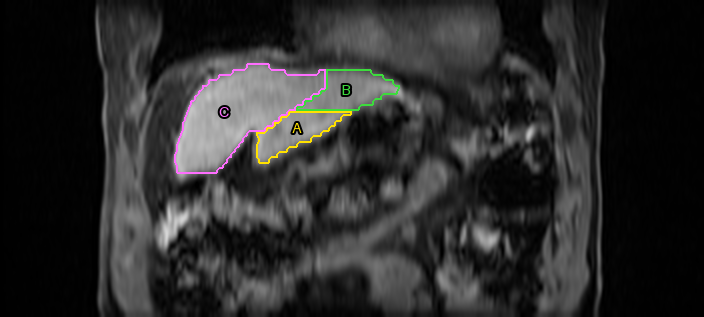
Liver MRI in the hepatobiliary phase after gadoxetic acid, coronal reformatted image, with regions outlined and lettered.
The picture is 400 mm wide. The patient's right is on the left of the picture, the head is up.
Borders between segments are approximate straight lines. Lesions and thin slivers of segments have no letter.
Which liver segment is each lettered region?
A: segment III
B: segment II
C: segment IV